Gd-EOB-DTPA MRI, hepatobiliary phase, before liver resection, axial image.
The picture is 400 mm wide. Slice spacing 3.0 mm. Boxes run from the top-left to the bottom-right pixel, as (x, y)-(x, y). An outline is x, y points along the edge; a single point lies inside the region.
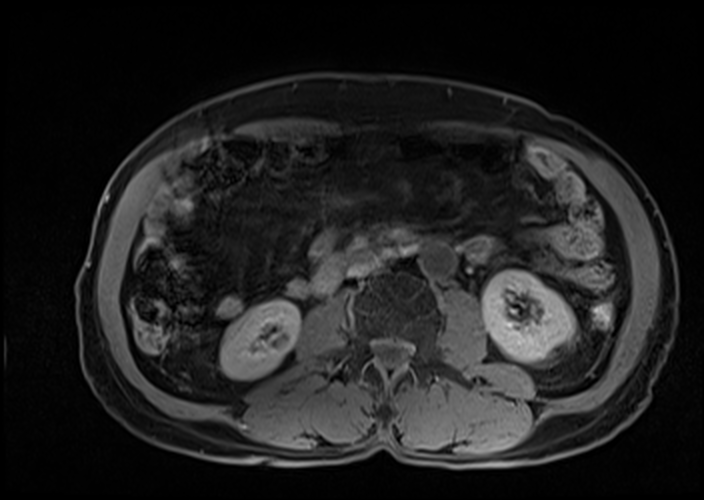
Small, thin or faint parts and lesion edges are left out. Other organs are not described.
The right paraspinal muscle group lies at outline (312, 374) (319, 376) (322, 386) (335, 380) (340, 384) (355, 384) (367, 392) (369, 421) (357, 441) (336, 443) (304, 429) (301, 433) (311, 438) (315, 445) (286, 447) (244, 435) (240, 423) (242, 412) (268, 396) (285, 392). The left paraspinal muscle group occupies outline (448, 378) (464, 390) (525, 402) (527, 425) (521, 439) (507, 449) (487, 453) (452, 453) (453, 441) (435, 447) (408, 447) (398, 443) (394, 431) (394, 402) (400, 392) (410, 386) (425, 388) (430, 382) (443, 388).